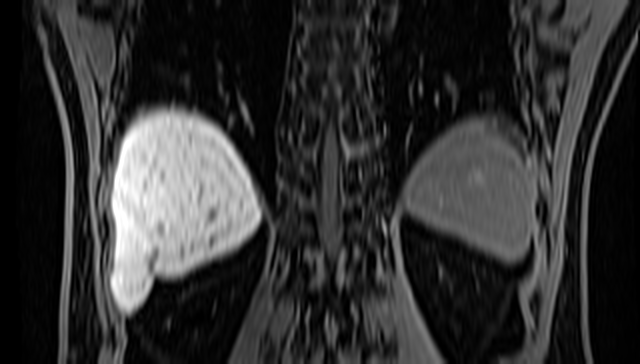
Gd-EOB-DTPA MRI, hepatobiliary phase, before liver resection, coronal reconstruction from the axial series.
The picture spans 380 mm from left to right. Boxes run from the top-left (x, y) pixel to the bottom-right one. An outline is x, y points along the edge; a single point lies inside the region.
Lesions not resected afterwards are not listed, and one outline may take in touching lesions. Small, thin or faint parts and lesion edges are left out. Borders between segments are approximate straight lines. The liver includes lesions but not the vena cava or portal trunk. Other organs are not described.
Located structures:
- Liver: (112, 111) to (259, 312)
- Spleen: (408, 126) to (531, 262)
No resected lesion lies on this slice.